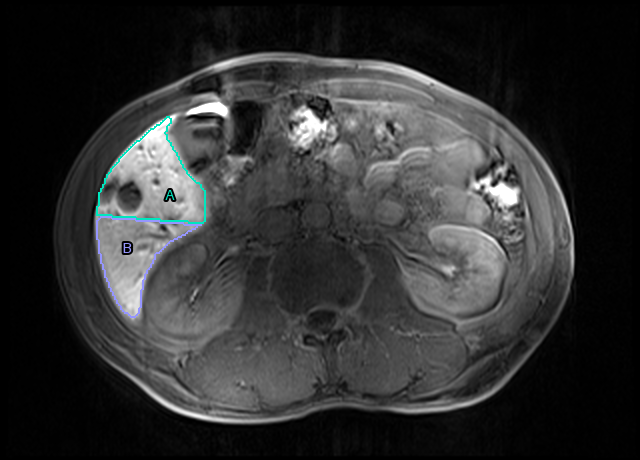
Hepatobiliary-phase MRI of the liver with Gd-EOB-DTPA, transverse slice, with lettered outlines.
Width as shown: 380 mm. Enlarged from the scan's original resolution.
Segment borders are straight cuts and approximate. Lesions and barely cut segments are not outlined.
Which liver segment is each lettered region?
A: S5
B: S6